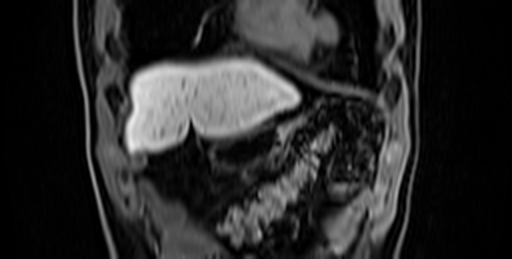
Hepatobiliary-phase MRI of the liver with Gd-EOB-DTPA, coronal reformatted image.
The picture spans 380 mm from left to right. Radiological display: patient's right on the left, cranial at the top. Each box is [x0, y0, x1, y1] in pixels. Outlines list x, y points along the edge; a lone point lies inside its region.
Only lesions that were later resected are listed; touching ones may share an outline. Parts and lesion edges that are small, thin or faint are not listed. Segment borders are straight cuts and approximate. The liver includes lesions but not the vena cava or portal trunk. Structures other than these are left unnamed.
{"liver": "[126, 61, 301, 149]"}
No lesion that was later resected is cut by this slice.